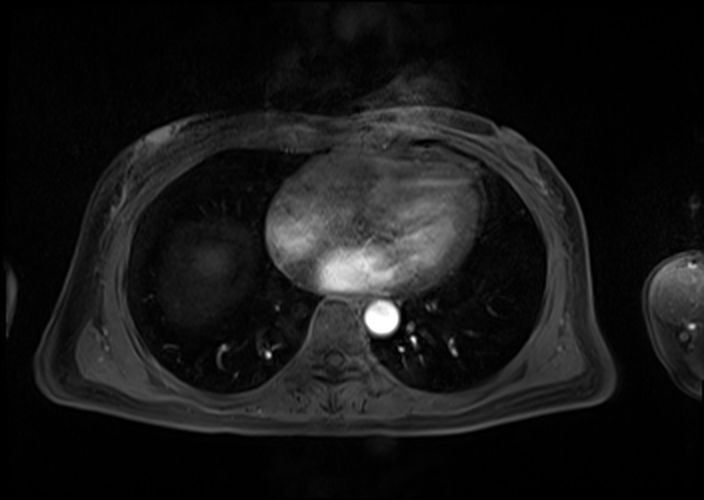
Gadoxetic acid (Gd-EOB-DTPA) enhanced liver MRI, hepatobiliary phase, transverse slice.
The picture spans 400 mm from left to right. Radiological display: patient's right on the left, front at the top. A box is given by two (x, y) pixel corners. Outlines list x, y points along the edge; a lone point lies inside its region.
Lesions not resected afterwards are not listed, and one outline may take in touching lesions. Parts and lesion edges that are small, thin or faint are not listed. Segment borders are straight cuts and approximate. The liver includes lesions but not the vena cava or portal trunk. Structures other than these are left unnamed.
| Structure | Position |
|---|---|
| liver | outline (202, 248) (213, 248) (225, 258) (225, 275) (215, 283) (204, 285) (192, 277) (192, 260) |
No lesion that was later resected is cut by this slice.